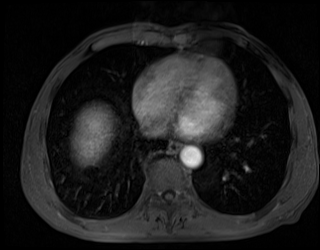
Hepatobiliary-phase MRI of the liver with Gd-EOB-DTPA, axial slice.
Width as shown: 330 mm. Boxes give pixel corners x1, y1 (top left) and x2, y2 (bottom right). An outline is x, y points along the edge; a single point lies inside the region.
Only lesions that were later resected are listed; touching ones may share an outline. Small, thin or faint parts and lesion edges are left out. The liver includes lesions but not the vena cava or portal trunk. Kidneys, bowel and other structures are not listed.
The liver lies at outline 90,106 101,106 109,113 111,119 111,137 109,146 105,152 96,159 88,161 80,158 78,155 76,143 74,141 74,132 81,114.
No resected lesion lies on this slice.